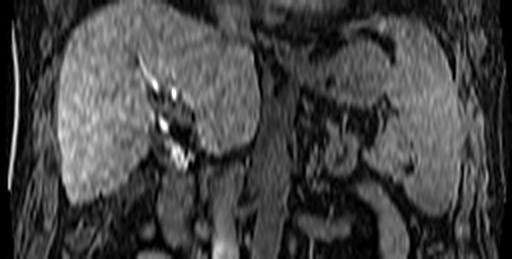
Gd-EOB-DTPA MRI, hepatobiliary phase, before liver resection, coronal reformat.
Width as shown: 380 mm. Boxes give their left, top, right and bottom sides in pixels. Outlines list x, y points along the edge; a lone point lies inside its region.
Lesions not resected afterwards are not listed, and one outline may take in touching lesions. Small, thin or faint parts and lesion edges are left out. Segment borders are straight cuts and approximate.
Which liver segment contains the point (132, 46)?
Segment VIII (right anterior section, superior).
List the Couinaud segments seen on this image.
Segments I, V and VIII.
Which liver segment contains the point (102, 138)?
Segment V (right anterior section, inferior).